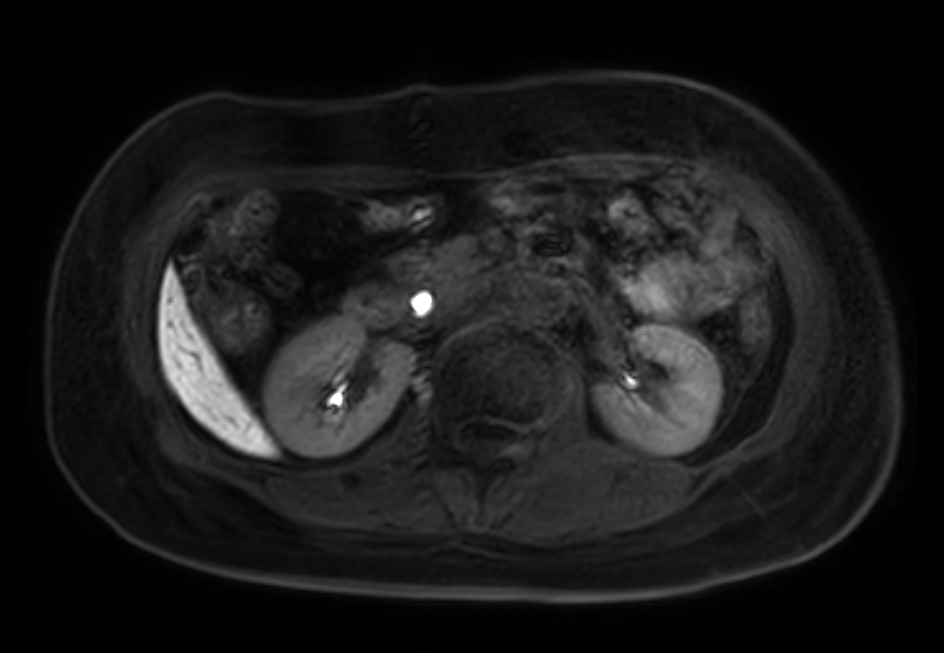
Hepatobiliary-phase MRI of the liver with Gd-EOB-DTPA, axial slice.
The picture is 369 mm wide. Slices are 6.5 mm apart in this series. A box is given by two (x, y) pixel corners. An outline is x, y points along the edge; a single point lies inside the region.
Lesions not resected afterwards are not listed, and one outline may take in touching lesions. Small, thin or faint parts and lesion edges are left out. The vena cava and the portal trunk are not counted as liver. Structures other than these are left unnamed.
{"liver": "outline (168, 272) (175, 276) (190, 321) (223, 379) (266, 440) (266, 452) (246, 449) (218, 433) (190, 409) (172, 381) (160, 340) (161, 294)"}
No lesion that was later resected is cut by this slice.